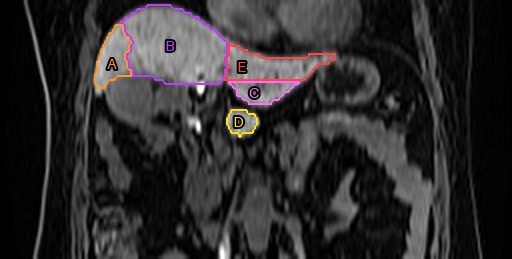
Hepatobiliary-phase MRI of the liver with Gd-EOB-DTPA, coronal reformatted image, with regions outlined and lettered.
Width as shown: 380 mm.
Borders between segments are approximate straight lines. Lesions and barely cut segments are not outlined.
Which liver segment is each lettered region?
A: segment VIII
B: segment IV
C: segment III
D: segment I
E: segment II